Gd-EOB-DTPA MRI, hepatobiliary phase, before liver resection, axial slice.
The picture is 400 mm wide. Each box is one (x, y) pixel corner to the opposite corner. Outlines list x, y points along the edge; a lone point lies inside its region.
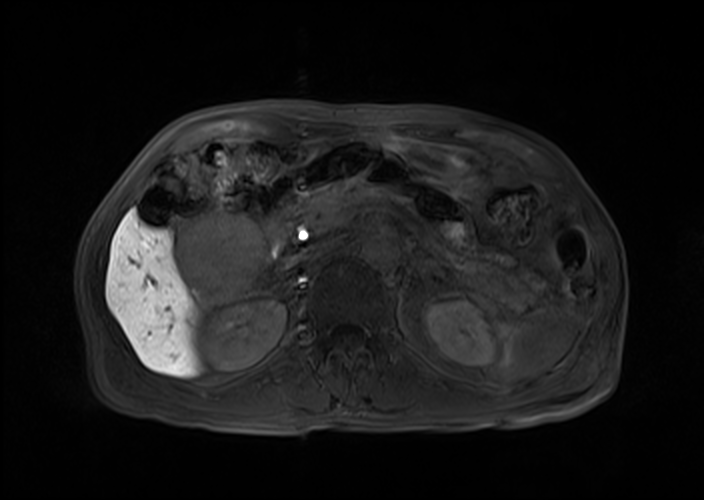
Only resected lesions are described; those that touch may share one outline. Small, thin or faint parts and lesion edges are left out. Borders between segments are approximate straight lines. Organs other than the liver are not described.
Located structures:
- Couinaud segment V: (223, 246)
- Couinaud segment VI: (157, 317)
- Focal liver lesion: (174, 210) to (263, 301); in Couinaud segment V, extending into Couinaud segment VI; 54 mm across on this slice; darker than the surrounding parenchyma